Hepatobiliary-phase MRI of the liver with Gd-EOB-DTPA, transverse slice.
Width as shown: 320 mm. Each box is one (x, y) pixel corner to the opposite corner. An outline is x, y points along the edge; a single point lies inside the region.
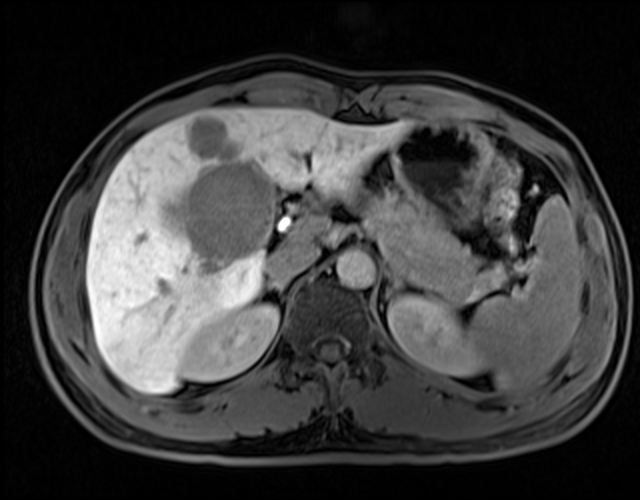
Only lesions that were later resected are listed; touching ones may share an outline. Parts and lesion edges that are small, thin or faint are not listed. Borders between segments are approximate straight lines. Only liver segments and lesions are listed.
Segment III (left lateral section, inferior) lies at (340, 150). Segment IV (left medial section) lies at (276, 139). Segment V (right anterior section, inferior) lies at (186, 203). Segment VI (right posterior section, inferior) lies at (142, 330). The focal liver lesion is seen at (158, 116) to (279, 277) and (260, 152) to (269, 163), located in segment V, measuring 82 mm on this slice (largest piece), hypointense relative to the liver.